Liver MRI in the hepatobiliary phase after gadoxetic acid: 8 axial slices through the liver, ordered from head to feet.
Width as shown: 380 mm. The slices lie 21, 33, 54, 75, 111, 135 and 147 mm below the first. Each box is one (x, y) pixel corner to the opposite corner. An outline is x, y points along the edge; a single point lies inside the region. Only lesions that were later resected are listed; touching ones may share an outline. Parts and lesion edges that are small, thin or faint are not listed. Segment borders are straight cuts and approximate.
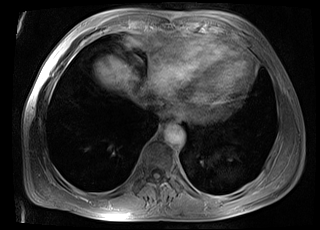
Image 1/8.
Seen here: segments IV and VIII.
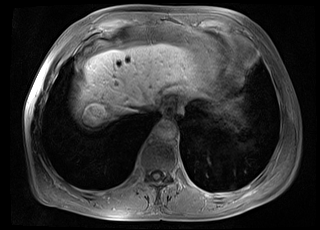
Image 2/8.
Seen here: segments II, IV, VII and VIII. Lesion at (81, 101) to (111, 128), located in segment VII, measuring 40 mm on this slice.
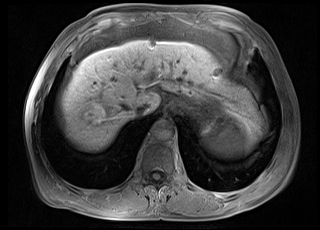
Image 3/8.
Seen here: segments I, II, IV, VII and VIII. Lesion at (83, 103) to (106, 124), lying in segment VII, longest diameter 29 mm here.
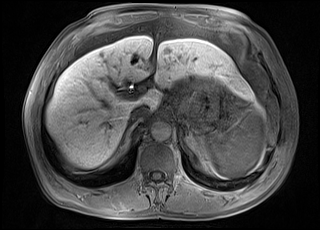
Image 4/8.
Seen here: segments I, III, IV, VII and VIII.
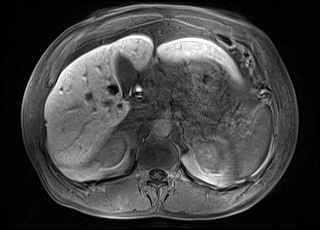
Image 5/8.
Seen here: segments III, IV, V and VI.
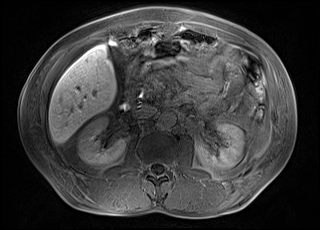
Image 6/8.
Seen here: segments V and VI.
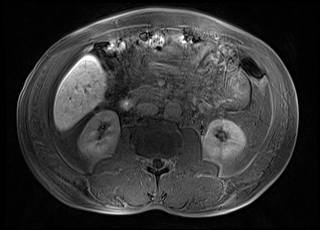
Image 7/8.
Seen here: segments V and VI.
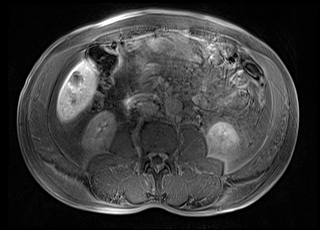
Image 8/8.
Seen here: the liver.
Summary: lesion in segment VII, up to 40 mm across; later resected. Pathology result on record: hepatocellular carcinoma. Non-tumoral liver on pathology: hepatitis.